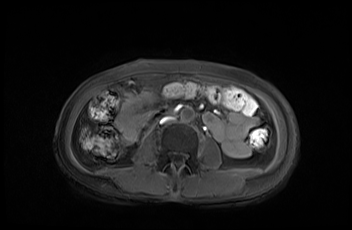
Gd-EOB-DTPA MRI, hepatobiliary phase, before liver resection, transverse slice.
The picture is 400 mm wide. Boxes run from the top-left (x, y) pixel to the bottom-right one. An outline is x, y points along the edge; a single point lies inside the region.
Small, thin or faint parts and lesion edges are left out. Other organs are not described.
{"right back muscle group (paraspinal)": "(116, 169) to (169, 194)", "left back muscle group (paraspinal)": "(182, 166) to (243, 197)"}